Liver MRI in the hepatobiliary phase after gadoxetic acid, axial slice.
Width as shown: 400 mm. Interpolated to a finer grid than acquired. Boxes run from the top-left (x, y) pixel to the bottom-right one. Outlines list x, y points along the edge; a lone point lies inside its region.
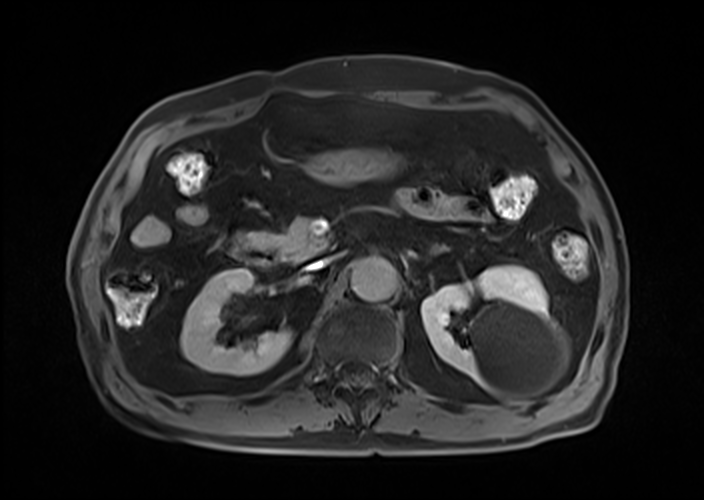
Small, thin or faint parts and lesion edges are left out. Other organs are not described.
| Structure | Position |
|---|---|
| right paraspinal musculature | outline 280,398 311,398 324,410 333,410 341,402 353,410 353,421 344,423 336,417 333,431 302,431 296,425 291,435 246,435 208,429 188,413 190,408 204,404 243,412 |
| left paraspinal musculature | outline 398,398 419,400 462,416 513,412 524,420 535,419 521,431 473,439 422,437 417,429 409,435 376,433 382,415 379,411 369,423 362,421 362,410 370,400 389,412 |